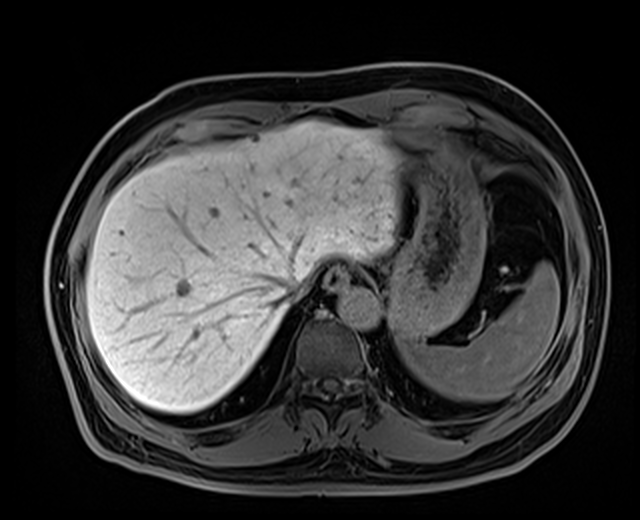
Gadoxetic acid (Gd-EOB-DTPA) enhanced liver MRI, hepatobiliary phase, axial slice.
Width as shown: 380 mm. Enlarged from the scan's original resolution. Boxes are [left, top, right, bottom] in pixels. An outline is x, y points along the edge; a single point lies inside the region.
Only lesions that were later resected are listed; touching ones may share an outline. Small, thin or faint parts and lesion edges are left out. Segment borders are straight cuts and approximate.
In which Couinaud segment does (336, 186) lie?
Segment 2.
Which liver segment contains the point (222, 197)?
Segment 4.
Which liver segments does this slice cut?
Segments 2, 4, 7 and 8.
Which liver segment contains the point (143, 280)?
Segment 8.